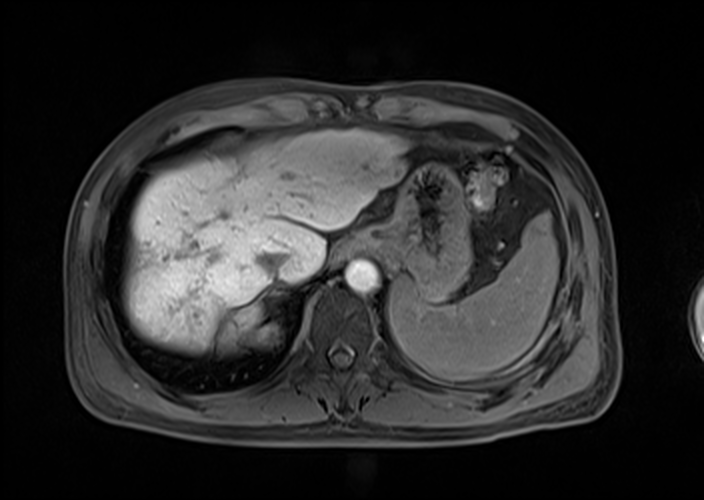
Gd-EOB-DTPA MRI, hepatobiliary phase, before liver resection, axial slice.
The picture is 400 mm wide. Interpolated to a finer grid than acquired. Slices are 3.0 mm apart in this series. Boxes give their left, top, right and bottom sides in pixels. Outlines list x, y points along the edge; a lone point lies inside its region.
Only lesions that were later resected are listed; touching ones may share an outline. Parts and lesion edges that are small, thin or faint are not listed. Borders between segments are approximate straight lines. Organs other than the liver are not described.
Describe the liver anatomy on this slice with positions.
Segment I (caudate lobe) lies at outline (292, 224) (309, 228) (325, 238) (325, 259) (315, 273) (288, 283) (278, 279) (284, 254) (276, 246) (282, 232). Segment II (left lateral section, superior) is seen at outline (352, 128) (389, 134) (409, 144) (405, 152) (405, 175) (387, 187) (380, 187) (375, 197) (341, 229) (324, 231) (303, 221) (294, 221) (288, 209) (284, 136) (310, 130). Segment IV (left medial section) lies at outline (282, 138) (287, 209) (293, 223) (281, 232) (277, 241) (170, 171) (198, 160) (247, 152). Segment VII (right posterior section, superior) is seen at outline (262, 268) (273, 272) (271, 283) (247, 303) (224, 307) (215, 320) (211, 337) (201, 347) (180, 347) (158, 341) (128, 321) (128, 290) (134, 282). Segment VIII (right anterior section, superior): outline (164, 172) (173, 172) (277, 242) (277, 253) (264, 253) (261, 269) (130, 281) (134, 208) (144, 188).